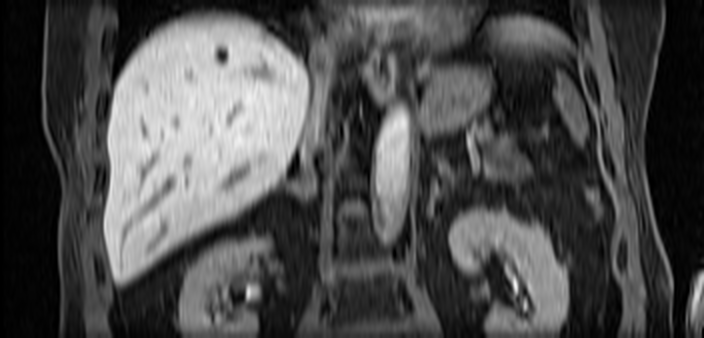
Preoperative liver MRI, hepatobiliary phase (gadoxetate), coronal reformatted image.
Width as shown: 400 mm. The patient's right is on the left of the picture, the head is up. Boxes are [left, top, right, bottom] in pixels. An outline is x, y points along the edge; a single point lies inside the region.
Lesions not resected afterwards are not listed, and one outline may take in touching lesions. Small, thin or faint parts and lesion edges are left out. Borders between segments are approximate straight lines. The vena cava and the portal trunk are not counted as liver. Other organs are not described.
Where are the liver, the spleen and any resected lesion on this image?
The liver lies at [104, 11, 309, 284]. Spleen: [490, 153, 531, 173] and [554, 79, 585, 131].
This slice passes through no resected lesion.